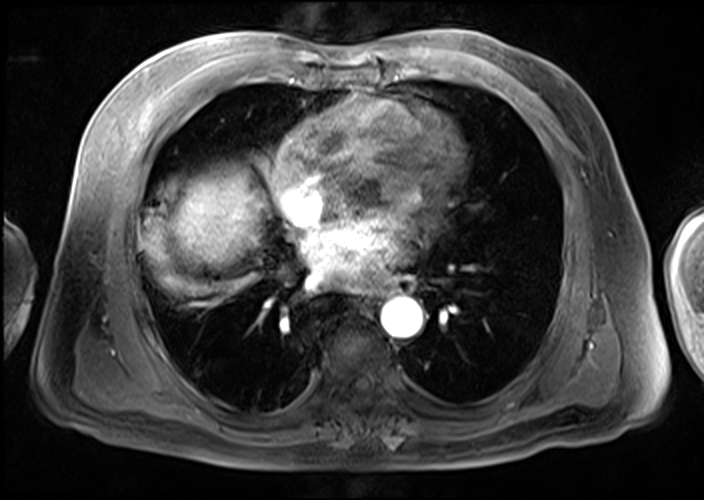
Preoperative liver MRI, hepatobiliary phase (gadoxetate), axial image.
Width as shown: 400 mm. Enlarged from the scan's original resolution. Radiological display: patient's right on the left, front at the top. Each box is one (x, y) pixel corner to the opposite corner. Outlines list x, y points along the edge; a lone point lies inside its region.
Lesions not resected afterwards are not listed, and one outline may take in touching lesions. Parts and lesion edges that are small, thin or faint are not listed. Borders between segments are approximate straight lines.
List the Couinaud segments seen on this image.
Segment VIII.
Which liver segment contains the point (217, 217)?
Segment VIII.
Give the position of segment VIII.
(172, 164) to (261, 267).